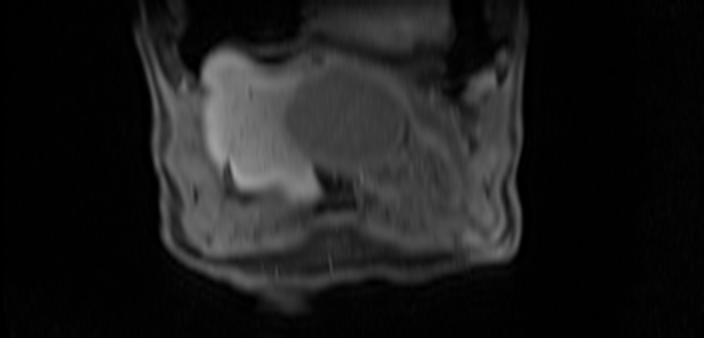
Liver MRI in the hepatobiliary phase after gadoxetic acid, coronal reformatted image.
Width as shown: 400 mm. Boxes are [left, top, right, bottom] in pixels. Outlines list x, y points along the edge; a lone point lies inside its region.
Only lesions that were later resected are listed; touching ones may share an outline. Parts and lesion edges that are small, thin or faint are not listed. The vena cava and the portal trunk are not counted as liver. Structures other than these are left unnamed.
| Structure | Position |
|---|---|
| liver | [202, 48, 415, 205] |
| lesion | [282, 69, 405, 173]; measuring 74 mm on this slice; hypointense relative to the liver |